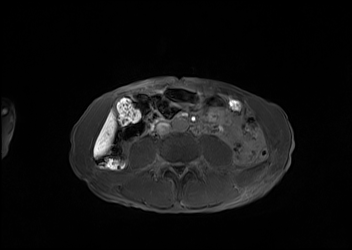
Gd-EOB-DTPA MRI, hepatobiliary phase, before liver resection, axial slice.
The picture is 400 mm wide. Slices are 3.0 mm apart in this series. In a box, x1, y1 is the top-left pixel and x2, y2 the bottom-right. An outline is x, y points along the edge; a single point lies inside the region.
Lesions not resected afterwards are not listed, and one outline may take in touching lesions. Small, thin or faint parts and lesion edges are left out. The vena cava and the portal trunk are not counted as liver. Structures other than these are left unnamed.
The liver occupies outline 110,113 111,113 111,117 114,123 114,131 113,132 112,138 109,141 108,148 104,152 98,155 95,155 94,149 95,148 96,142.
This slice passes through no resected lesion.